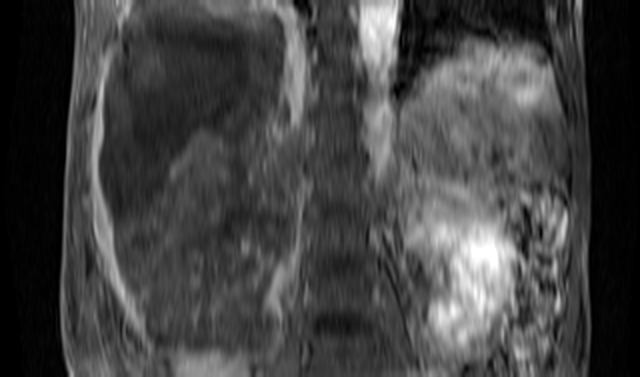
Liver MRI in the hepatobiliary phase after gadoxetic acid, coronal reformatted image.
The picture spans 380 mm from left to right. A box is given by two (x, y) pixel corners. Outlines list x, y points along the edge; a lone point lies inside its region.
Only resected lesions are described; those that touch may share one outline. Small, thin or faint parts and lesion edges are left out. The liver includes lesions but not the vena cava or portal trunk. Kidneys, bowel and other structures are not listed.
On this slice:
- Liver: box (88, 0)-(311, 364) and point (492, 62)
- Spleen: outline (481, 106) (536, 106) (539, 122) (547, 130) (561, 131) (567, 175) (554, 182) (525, 176) (536, 169) (530, 158) (522, 157) (536, 151) (530, 145) (536, 136) (479, 129) (490, 116)
- Hepatic lesion: (96, 0)-(311, 364); 234 mm across on this slice; darker than the surrounding parenchyma